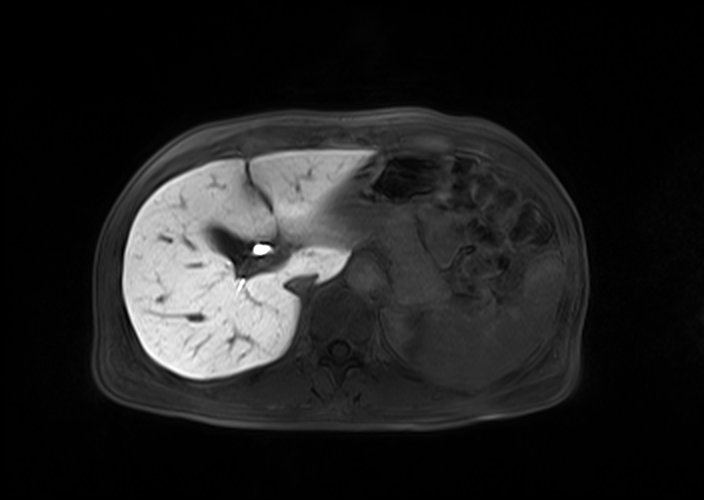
Hepatobiliary-phase MRI of the liver with Gd-EOB-DTPA, axial image.
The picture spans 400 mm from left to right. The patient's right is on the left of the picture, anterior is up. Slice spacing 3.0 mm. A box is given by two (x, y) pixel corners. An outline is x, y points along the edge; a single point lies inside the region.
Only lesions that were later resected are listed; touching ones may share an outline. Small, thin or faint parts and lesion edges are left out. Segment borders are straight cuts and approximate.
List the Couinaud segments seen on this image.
Segments I, III, IV, V and VI.
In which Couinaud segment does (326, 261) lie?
Segment I.
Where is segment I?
Outline (310, 244) (345, 246) (349, 257) (333, 277) (321, 283) (316, 283) (317, 273) (288, 277) (284, 264) (290, 261) (294, 252).